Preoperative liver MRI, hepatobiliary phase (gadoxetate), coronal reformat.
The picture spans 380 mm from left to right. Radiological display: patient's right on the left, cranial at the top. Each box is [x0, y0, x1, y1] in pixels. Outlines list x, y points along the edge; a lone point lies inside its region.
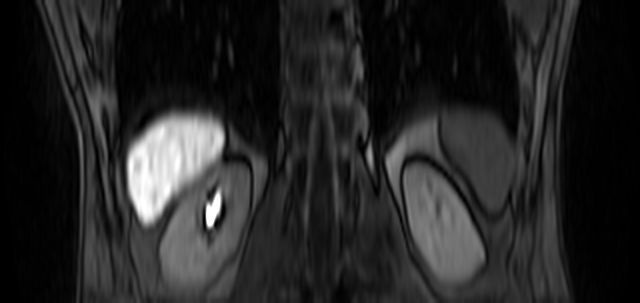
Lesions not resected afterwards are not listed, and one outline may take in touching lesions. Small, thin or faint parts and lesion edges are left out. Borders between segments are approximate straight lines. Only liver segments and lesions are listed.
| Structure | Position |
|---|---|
| segment VI | (173, 152) |
No lesion that was later resected is cut by this slice.